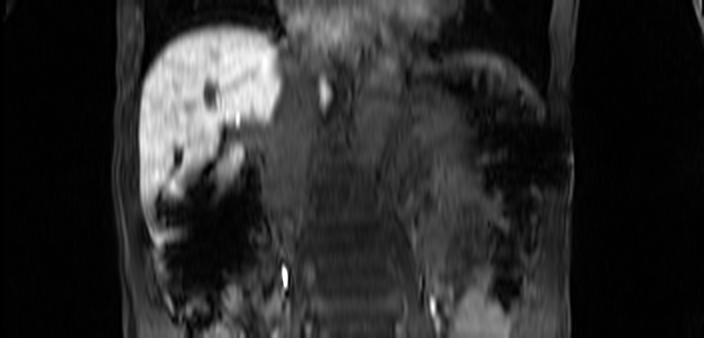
Hepatobiliary-phase MRI of the liver with Gd-EOB-DTPA, coronal reformat.
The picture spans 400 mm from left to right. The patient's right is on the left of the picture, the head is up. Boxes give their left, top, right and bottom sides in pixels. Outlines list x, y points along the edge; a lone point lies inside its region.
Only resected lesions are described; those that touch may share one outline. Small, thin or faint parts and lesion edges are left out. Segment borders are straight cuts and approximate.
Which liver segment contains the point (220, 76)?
Segment VIII.
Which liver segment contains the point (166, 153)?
Segment V.
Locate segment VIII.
Outline (199, 26) (246, 26) (249, 32) (262, 37) (281, 59) (279, 67) (283, 70) (283, 83) (270, 126) (138, 125) (140, 80) (164, 48) (177, 37) (196, 32).
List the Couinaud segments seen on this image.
Segments I, V and VIII.